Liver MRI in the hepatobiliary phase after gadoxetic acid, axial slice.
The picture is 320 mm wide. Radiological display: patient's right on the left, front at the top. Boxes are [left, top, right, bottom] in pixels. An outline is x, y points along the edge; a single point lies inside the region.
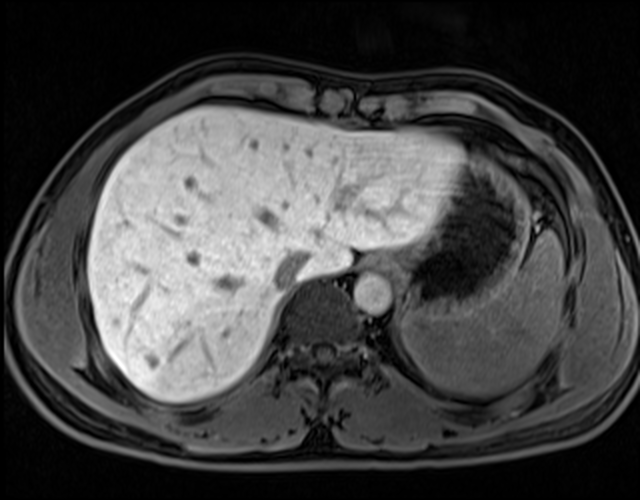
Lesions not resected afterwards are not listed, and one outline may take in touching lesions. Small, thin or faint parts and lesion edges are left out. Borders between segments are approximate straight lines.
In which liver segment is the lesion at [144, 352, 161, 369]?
Segment VII.
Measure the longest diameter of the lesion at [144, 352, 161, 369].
About 10 mm.
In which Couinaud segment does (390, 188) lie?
Segment II (left lateral section, superior).
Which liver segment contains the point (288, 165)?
Segment IV (left medial section).
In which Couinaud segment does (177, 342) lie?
Segment VII (right posterior section, superior).
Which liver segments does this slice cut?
Segments I, II, IV, VII and VIII.
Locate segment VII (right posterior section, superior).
Outline 254,278 273,278 279,299 255,359 235,381 219,391 185,401 152,397 126,377 102,343 90,284 177,284.
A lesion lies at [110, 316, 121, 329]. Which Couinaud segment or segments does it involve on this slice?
Segment VII.